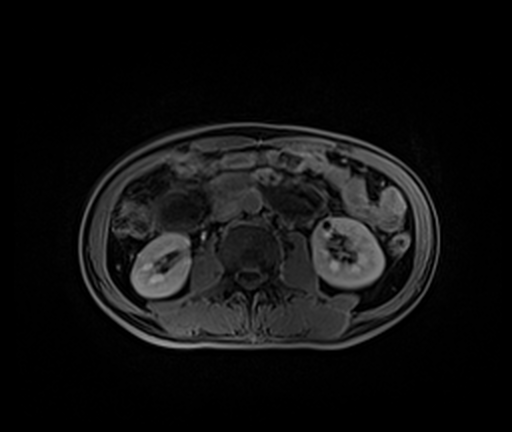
Hepatobiliary-phase MRI of the liver with Gd-EOB-DTPA, transverse slice.
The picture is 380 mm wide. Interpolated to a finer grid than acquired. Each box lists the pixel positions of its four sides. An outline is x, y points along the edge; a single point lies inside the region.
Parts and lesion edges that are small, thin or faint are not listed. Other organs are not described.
{"right paraspinal muscle group (erector spinae)": "left=158, top=290, right=245, bottom=335", "left paraspinal muscle group (erector spinae)": "left=258, top=294, right=347, bottom=337"}